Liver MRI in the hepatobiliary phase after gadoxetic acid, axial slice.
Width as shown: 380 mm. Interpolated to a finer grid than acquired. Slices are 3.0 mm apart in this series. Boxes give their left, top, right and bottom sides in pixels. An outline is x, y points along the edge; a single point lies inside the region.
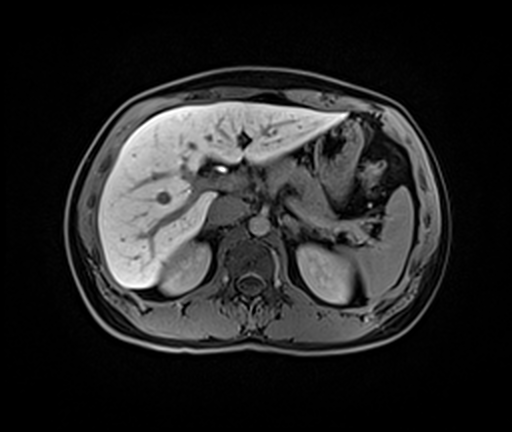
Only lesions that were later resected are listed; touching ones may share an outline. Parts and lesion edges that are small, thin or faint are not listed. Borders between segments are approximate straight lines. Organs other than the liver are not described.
Couinaud segment III is seen at (274, 130). Couinaud segment IV lies at (218, 125). Couinaud segment V lies at (157, 158). Couinaud segment VI: (139, 231).